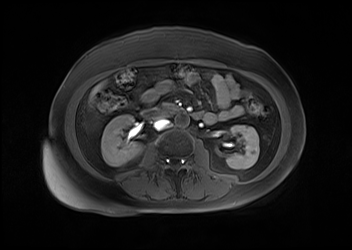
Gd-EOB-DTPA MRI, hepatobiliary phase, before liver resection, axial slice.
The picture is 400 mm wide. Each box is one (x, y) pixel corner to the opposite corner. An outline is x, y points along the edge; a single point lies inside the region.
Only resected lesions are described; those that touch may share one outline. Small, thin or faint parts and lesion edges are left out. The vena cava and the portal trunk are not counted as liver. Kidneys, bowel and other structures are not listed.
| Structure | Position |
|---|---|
| liver | (98, 87) |
| right back muscle group (paraspinal) | outline 144,171 150,178 153,173 155,174 154,180 157,186 159,179 165,178 172,187 172,192 161,199 154,198 147,193 143,195 146,200 134,196 126,189 124,182 133,177 139,177 |
| left back muscle group (paraspinal) | outline 197,174 208,174 212,180 229,181 230,185 228,190 213,199 207,199 206,195 199,198 191,198 187,196 184,193 183,182 187,177 193,177 196,181 |
No resected lesion lies on this slice.